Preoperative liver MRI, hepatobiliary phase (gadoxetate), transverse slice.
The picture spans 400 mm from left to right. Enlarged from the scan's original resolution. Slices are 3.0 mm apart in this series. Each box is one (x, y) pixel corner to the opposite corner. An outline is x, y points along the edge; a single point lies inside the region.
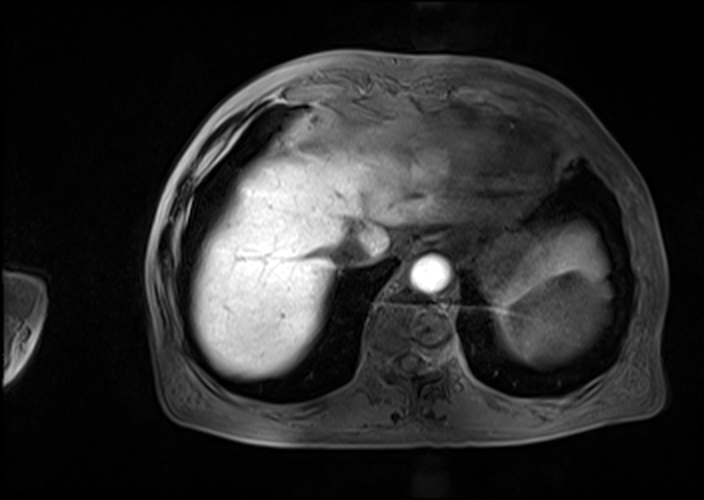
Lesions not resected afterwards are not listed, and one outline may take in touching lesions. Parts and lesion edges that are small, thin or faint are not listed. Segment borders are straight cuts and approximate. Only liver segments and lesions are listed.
Segment I lies at (373, 239). Segment II lies at (389, 192). Segment IV lies at (321, 186). Segment VII lies at (252, 318). Segment VIII lies at (260, 225).
No resected lesion lies on this slice.